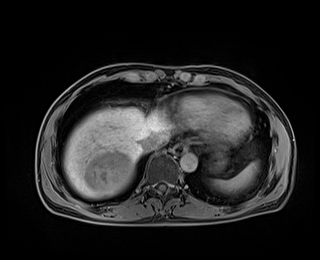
Liver MRI in the hepatobiliary phase after gadoxetic acid: 10 axial images, cranial to caudal.
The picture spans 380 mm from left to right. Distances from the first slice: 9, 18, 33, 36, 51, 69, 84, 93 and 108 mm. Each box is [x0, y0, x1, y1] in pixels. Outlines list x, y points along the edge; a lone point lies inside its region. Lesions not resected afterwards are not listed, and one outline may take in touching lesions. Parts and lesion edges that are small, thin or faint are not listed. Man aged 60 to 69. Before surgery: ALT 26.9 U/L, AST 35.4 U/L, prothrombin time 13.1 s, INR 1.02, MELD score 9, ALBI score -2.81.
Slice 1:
Cuts the liver. Lesion 1 at [84, 150, 133, 193], measuring 64 mm on this slice, hypointense to the surrounding liver.
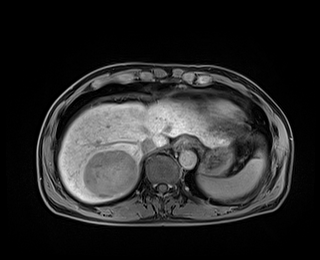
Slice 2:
Cuts the liver. Lesion 1 at [83, 150, 139, 199], longest diameter 69 mm here, hypointense to the surrounding liver.
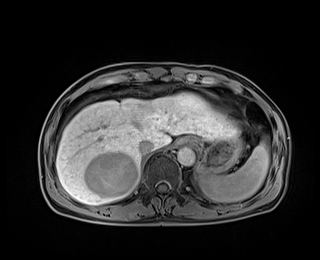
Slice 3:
Cuts the liver. Lesion 1 at [84, 152, 138, 199], 66 mm across on this slice, darker than the surrounding parenchyma.
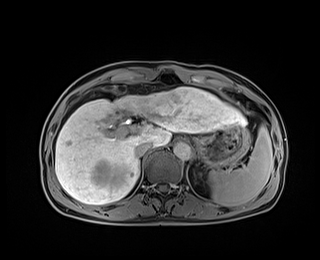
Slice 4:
Cuts the liver. Lesion 1 at [90, 159, 133, 192], 53 mm across on this slice, hypointense to the surrounding liver. Lesion 2 at [168, 92, 182, 104], longest diameter 21 mm here.
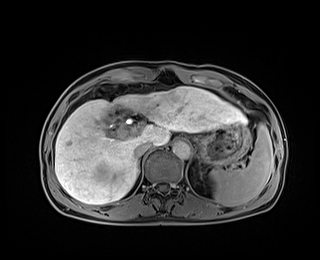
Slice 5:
Cuts the liver. Lesion 1 at [92, 159, 127, 185], longest diameter 44 mm here, darker than the surrounding parenchyma. Lesion 2 at [164, 90, 181, 101], 20 mm across on this slice.
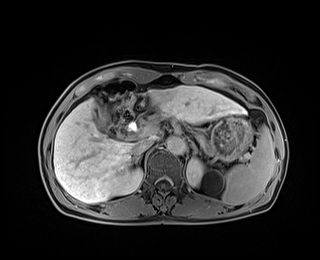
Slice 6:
Cuts the liver.
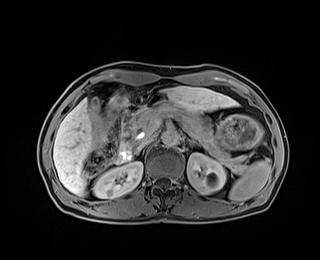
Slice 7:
Cuts the liver.
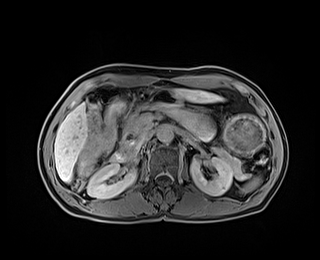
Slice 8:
Cuts the liver.
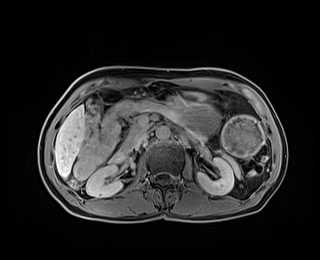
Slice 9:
Cuts the liver.
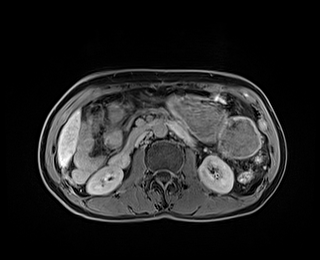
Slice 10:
Cuts the liver.
Summary: lesion 1, up to 69 mm across; lesion 2, up to 21 mm across; later resected. Pathology result on record: hepatocellular carcinoma. Pathology of the surrounding liver: fibrosis or cirrhosis.
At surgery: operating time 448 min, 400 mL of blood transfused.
Post-hepatectomy liver failure of grade B or C was recorded.